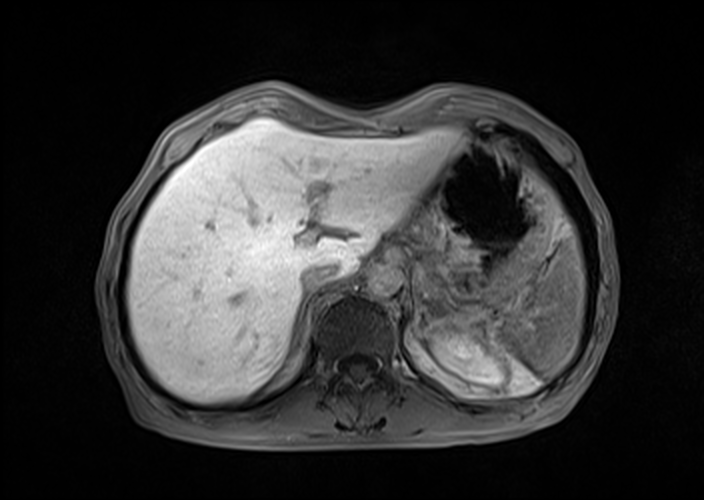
Gd-EOB-DTPA MRI, hepatobiliary phase, before liver resection, axial slice.
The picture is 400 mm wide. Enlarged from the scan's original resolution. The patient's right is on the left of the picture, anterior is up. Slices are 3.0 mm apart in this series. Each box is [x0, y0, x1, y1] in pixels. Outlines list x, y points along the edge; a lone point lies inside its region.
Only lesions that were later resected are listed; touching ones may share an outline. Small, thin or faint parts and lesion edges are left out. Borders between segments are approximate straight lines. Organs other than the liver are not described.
Findings:
- Couinaud segment I: outline 352,236 377,236 375,247 361,256 361,263 353,273 334,277 335,265 304,267 310,248 320,238 339,238 347,242
- Couinaud segment III: outline 430,128 453,128 461,132 461,137 435,177 385,235 378,239 377,235 352,235 341,229 324,227 322,138 407,138
- Couinaud segment IV: outline 252,118 273,118 321,138 323,237 313,242 303,267 188,155 210,136 241,128
- Couinaud segment VII: outline 294,282 301,282 301,303 293,314 283,363 247,399 200,405 170,395 152,379 132,345 130,326 163,320
- Couinaud segment VIII: outline 186,156 191,156 292,260 305,269 293,283 132,325 126,311 126,276 134,234 164,178